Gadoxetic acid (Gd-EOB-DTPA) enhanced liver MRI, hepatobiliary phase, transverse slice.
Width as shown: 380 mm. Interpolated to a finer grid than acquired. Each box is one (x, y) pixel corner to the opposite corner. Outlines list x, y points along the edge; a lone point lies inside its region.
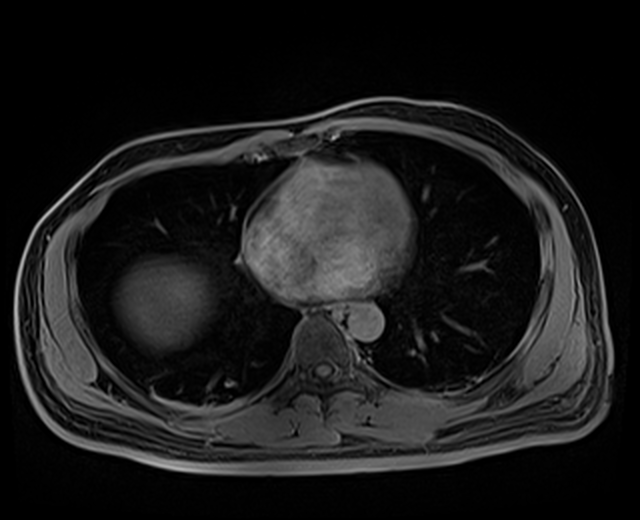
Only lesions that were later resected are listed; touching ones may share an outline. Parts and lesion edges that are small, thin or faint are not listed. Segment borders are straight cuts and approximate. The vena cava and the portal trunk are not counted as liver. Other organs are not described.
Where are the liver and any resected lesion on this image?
The liver is seen at (181, 291).